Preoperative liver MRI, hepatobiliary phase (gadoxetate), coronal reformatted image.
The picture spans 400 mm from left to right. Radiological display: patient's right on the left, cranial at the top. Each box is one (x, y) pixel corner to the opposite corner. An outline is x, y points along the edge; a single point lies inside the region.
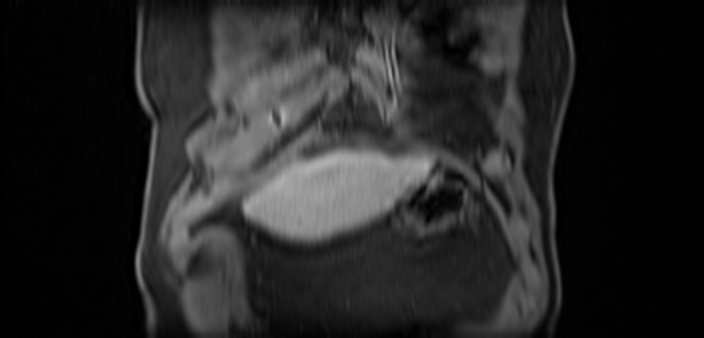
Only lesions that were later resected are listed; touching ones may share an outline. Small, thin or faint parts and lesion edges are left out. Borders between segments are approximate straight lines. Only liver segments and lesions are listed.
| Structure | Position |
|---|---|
| segment III | outline 343,148 374,148 394,158 399,153 437,157 424,179 397,196 386,216 333,231 326,242 289,242 263,226 259,216 244,215 244,196 277,169 |